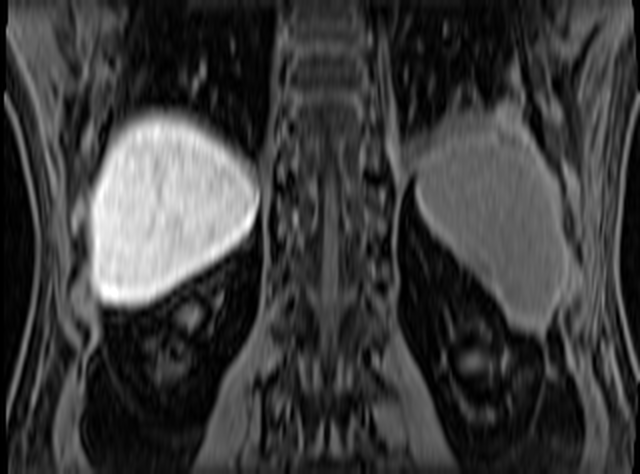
Gadoxetic acid (Gd-EOB-DTPA) enhanced liver MRI, hepatobiliary phase, coronal reconstruction from the axial series.
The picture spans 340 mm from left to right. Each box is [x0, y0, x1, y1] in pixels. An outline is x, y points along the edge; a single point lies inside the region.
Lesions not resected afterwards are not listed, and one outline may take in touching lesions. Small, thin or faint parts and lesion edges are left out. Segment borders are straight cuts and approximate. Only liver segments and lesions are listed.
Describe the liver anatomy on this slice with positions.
Couinaud segment VI lies at outline 101,177 246,177 261,202 251,235 222,262 213,262 202,275 161,295 158,302 147,302 144,308 115,308 104,301 94,281 90,238. Couinaud segment VII: outline 143,119 180,119 183,125 194,125 205,138 222,145 245,176 103,177 112,146 131,125 140,125.
No resected lesion lies on this slice.